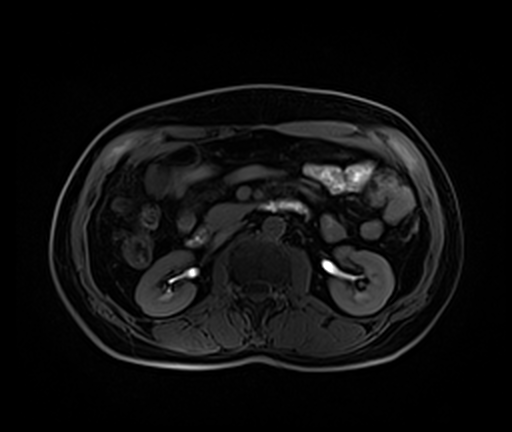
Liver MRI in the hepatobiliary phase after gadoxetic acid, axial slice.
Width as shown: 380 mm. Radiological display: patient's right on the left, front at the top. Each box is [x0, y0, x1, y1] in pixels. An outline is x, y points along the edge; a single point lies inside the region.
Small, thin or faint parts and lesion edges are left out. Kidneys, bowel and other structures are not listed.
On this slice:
- Right back muscle group (paraspinal): outline 222,310 227,310 228,318 236,310 245,312 249,318 249,333 239,347 218,343 217,351 184,351 160,343 152,335 156,326
- Left back muscle group (paraspinal): outline 288,310 300,314 304,310 315,310 325,314 319,322 320,328 327,328 330,320 355,322 365,328 367,337 337,351 280,347 270,333 270,326 274,318